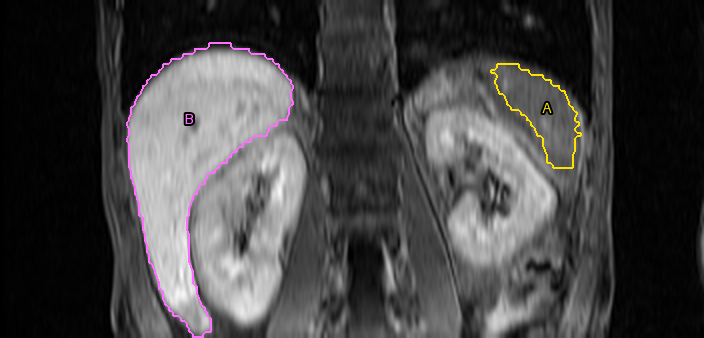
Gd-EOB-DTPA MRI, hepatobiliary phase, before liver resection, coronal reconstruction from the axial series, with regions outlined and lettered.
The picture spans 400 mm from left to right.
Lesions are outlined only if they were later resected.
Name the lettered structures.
A: spleen
B: liver